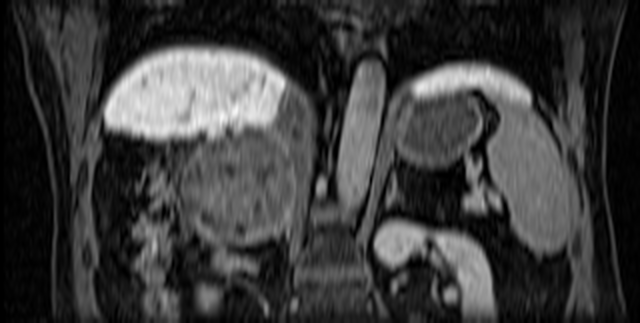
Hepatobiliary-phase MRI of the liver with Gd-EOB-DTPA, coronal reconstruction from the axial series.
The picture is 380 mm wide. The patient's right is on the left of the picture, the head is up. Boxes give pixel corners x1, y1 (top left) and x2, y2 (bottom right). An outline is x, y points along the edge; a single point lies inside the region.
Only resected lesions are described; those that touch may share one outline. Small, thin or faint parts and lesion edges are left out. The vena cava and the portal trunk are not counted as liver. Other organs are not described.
{"liver": "x1=106 y1=45 x2=307 y2=256 and x1=414 y1=66 x2=529 y2=100", "spleen": "x1=494 y1=101 x2=571 y2=251", "focal liver lesion": "x1=182 y1=121 x2=307 y2=256; longest diameter 88 mm here; hypointense to the surrounding liver"}